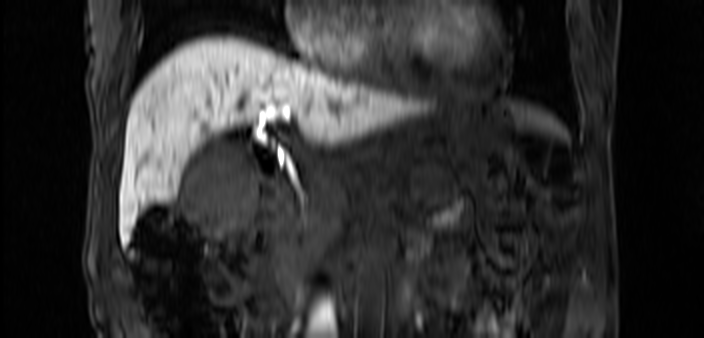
Gd-EOB-DTPA MRI, hepatobiliary phase, before liver resection, coronal reconstruction from the axial series.
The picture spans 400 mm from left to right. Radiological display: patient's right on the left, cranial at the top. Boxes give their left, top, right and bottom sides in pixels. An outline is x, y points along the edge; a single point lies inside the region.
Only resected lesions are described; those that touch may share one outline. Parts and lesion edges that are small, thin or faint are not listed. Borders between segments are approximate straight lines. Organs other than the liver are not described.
{"Couinaud segment II": "outline (310, 74) (330, 74) (345, 85) (367, 85) (369, 90) (412, 95) (433, 104) (409, 120) (395, 120) (392, 126) (298, 126) (296, 117) (310, 104)", "Couinaud segment III": "outline (298, 127) (383, 127) (383, 130) (359, 136) (356, 142) (305, 142)", "Couinaud segment IV": "outline (247, 42) (260, 42) (271, 53) (278, 53) (281, 58) (298, 63) (301, 69) (309, 70) (309, 104) (293, 120) (269, 120) (266, 126) (240, 125) (244, 104) (242, 91) (250, 77)", "Couinaud segment V": "outline (124, 143) (197, 143) (188, 168) (203, 153) (240, 148) (261, 180) (257, 215) (243, 223) (242, 231) (197, 231) (177, 189) (172, 200) (151, 200) (143, 207) (123, 247)", "Couinaud segment VIII": "outline (207, 32) (240, 32) (251, 38) (245, 43) (249, 77) (241, 91) (239, 125) (219, 126) (220, 136) (203, 136) (200, 142) (124, 142) (130, 101) (138, 85) (179, 42) (204, 37)", "focal liver lesion": "outline (237, 148) (245, 154) (249, 167) (257, 170) (261, 180) (257, 215) (243, 223) (242, 231) (227, 231) (224, 226) (197, 231) (188, 215) (190, 207) (178, 199) (190, 165) (196, 164) (205, 153) (234, 153); in Couinaud segment V; 53 mm across on this slice; darker than the surrounding parenchyma"}